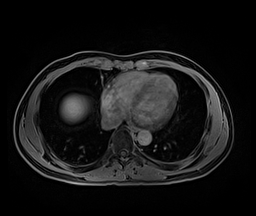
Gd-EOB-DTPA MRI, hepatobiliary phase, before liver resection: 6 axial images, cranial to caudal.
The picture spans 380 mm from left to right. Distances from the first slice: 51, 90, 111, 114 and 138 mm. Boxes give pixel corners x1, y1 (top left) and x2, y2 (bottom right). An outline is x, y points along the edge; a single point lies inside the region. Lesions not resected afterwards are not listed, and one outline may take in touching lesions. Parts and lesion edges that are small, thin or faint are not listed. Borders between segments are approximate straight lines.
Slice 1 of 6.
Cuts S8.
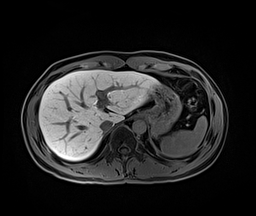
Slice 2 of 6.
Cuts S1, S3, S4, S7 and S8.
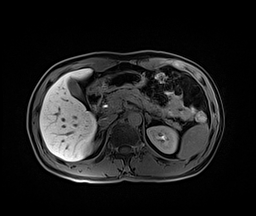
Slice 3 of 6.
Cuts S4, S5 and S6.
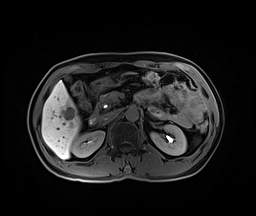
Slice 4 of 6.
Cuts S5 and S6. Hepatic lesion at x1=62 y1=107 x2=74 y2=120, located in S5, 21 mm across on this slice, darker than the surrounding parenchyma.
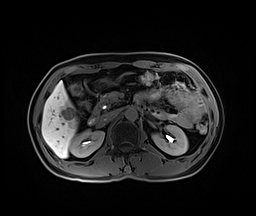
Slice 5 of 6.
Cuts S5 and S6. Hepatic lesion at x1=61 y1=107 x2=74 y2=119, located in S5, 21 mm across on this slice, darker than the surrounding parenchyma.
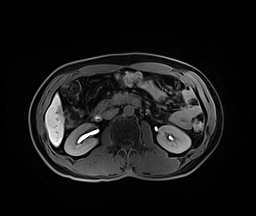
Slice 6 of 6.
Cuts the liver.
Overall: hepatic lesion in S5, up to 21 mm across; later resected. Pathology result on record: intrahepatic cholangiocarcinoma.